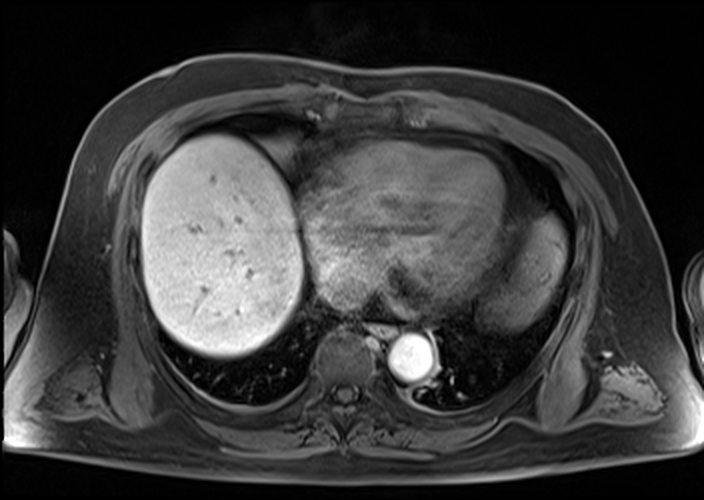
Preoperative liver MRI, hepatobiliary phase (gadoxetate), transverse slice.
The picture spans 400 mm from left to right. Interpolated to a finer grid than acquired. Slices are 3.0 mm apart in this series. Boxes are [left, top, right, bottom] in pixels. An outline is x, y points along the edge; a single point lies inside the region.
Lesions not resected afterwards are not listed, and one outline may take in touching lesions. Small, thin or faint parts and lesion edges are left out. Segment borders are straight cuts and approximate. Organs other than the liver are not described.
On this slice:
- Segment IV: (227, 170)
- Segment VII: (238, 331)
- Segment VIII: (200, 257)